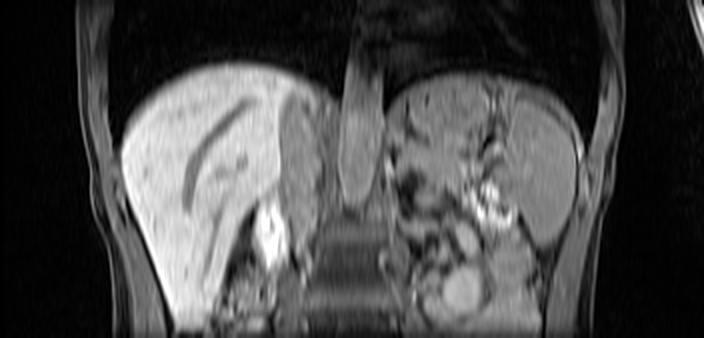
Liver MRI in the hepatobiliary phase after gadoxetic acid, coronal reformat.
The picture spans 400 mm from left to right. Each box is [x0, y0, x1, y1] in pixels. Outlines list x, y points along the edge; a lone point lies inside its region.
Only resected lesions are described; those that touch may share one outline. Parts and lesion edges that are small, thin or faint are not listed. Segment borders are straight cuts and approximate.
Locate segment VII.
Outline 207,63 260,63 263,69 291,80 291,93 283,101 285,109 279,112 278,142 241,142 234,122 218,114 222,99 214,94 181,94 170,88 177,79 198,74.
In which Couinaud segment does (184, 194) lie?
Segment V.
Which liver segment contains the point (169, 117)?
Segment VIII.
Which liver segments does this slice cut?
Segments V, VI, VII and VIII.
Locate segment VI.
Outline 239,142 277,143 281,167 277,183 267,191 277,199 257,200 254,205 249,205 247,215 237,223 239,230 236,231 236,149.
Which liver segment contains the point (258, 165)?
Segment VI.